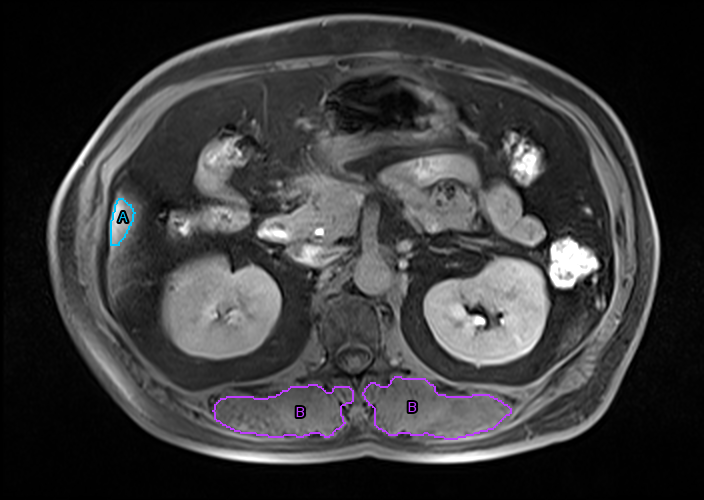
Gd-EOB-DTPA MRI, hepatobiliary phase, before liver resection, axial image, with regions outlined and lettered.
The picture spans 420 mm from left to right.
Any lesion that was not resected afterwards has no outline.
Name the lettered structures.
A: liver
B: back muscle group (paraspinal)